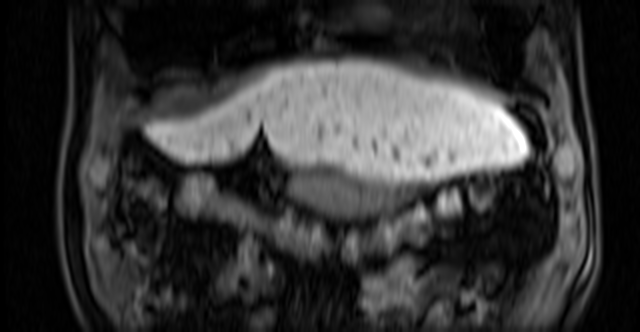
Hepatobiliary-phase MRI of the liver with Gd-EOB-DTPA, coronal reformat.
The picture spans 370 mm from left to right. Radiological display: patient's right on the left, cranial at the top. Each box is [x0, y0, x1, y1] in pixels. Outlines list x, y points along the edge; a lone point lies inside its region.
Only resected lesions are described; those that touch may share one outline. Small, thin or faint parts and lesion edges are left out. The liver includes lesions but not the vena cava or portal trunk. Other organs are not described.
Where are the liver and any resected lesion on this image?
The liver occupies outline 287,62 384,62 415,78 454,83 510,114 525,154 514,165 457,170 455,175 431,175 428,181 379,181 376,175 350,175 340,165 289,165 272,149 262,123 243,154 230,160 179,160 154,138 156,125 194,119.